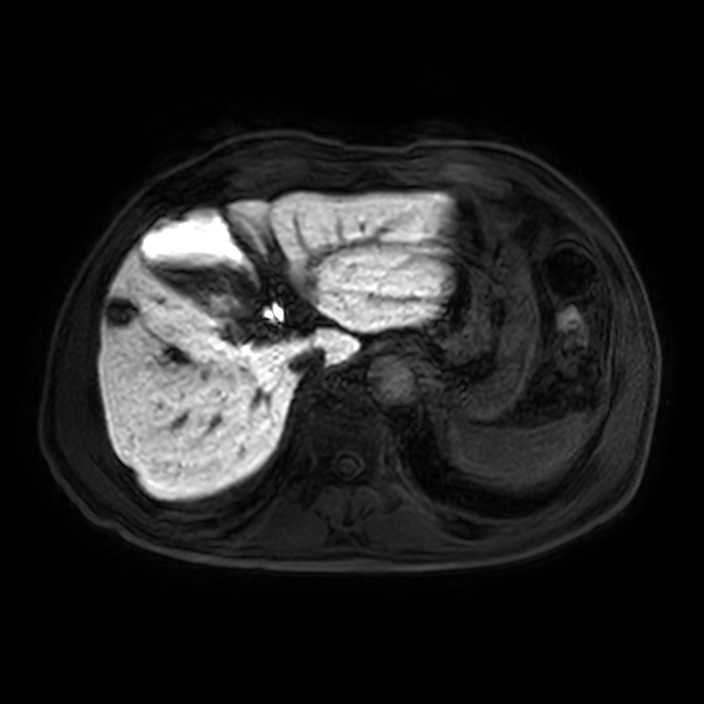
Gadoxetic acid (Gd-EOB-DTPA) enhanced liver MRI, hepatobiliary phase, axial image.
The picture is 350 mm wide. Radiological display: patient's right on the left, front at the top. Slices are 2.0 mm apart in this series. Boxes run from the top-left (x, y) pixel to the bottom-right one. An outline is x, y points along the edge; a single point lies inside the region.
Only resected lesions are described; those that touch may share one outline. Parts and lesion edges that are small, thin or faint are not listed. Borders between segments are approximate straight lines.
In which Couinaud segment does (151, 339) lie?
Segment V.
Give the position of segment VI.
Outline 278,364 285,364 295,378 283,425 267,457 243,477 209,493 158,497 146,489 138,472 118,455 110,437 104,400 198,380 213,382 216,374 265,370.
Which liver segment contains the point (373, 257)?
Segment III.
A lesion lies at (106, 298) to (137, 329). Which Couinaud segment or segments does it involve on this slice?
Segment V.
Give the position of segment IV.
Outline 238,202 261,202 262,204 267,204 271,212 271,227 266,227 257,235 246,231 232,217 232,206.
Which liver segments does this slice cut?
Segments I, III, IV, V and VI.